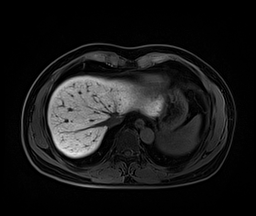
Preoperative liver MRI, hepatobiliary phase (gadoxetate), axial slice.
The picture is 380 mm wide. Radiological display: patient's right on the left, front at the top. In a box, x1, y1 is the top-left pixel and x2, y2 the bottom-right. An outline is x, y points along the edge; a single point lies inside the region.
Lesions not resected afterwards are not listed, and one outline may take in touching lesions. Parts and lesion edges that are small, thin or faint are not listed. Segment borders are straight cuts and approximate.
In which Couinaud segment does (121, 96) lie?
Segment 2.
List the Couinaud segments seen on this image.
Segments 2, 4, 7 and 8.
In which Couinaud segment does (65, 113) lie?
Segment 8.